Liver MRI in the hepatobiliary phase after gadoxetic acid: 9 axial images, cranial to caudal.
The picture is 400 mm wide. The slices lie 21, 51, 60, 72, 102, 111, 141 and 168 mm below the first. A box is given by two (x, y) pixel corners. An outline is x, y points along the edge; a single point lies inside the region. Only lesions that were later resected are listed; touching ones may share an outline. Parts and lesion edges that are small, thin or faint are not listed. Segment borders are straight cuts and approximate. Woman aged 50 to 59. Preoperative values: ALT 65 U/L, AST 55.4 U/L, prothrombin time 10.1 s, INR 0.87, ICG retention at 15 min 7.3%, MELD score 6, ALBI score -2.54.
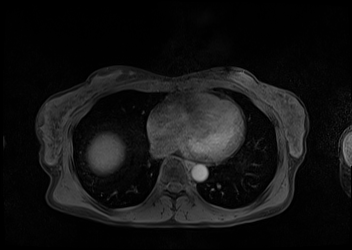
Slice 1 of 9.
Shows segments IV and VIII.
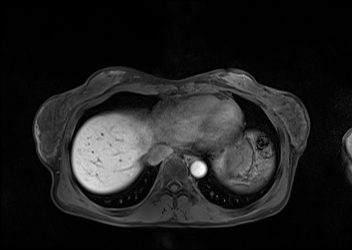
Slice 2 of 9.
Shows segments IV, VII and VIII.
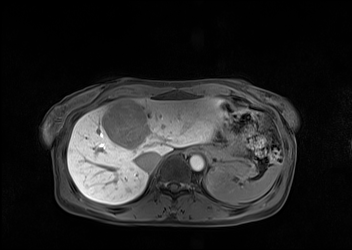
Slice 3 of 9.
Shows segments I, II, IV, VII and VIII. Focal liver lesion at (102, 100)-(152, 149), in segment IV, measuring 60 mm on this slice, hypointense relative to the liver.
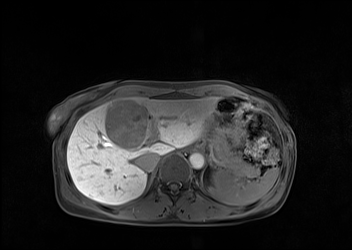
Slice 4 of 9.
Shows segments I, II, IV, VII and VIII. Focal liver lesion at (105, 100)-(148, 149), lying in segment IV, longest diameter 59 mm here, darker than the surrounding parenchyma.
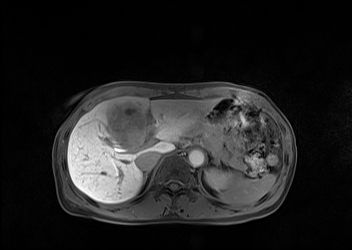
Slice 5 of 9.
Shows segments I, III, IV, VII and VIII. Focal liver lesion at (108, 102)-(148, 151), lying in segment IV, 58 mm across on this slice, hypointense to the surrounding liver.
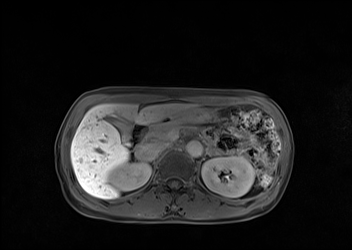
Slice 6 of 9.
Shows segments III, IV, V and VI.
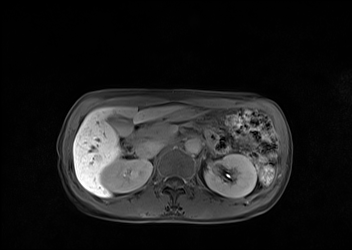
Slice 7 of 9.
Shows segments III, IV, V and VI.
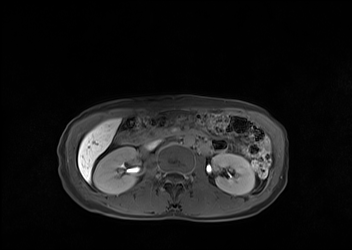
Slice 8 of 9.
Shows the liver.
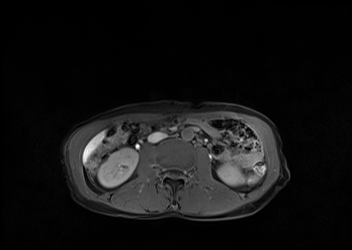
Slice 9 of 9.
Shows the liver.
Overall: focal liver lesion in segment IV, up to 60 mm across; later resected. Pathology after resection: hepatocellular carcinoma.
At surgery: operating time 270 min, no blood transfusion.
No post-hepatectomy liver failure of grade B or C was recorded.